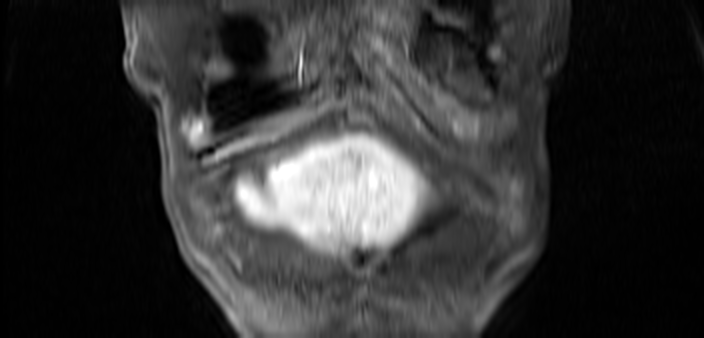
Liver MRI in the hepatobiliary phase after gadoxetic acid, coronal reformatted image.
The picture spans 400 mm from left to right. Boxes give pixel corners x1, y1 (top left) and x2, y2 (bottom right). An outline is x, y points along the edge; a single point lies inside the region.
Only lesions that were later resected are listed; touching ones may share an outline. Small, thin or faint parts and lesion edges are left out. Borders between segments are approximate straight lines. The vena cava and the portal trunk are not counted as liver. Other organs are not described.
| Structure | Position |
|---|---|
| liver | x1=234 y1=132 x2=445 y2=263 |
This slice passes through no resected lesion.